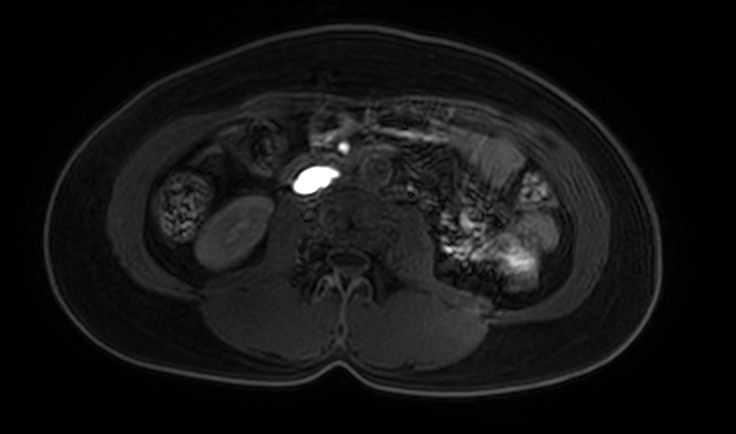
Preoperative liver MRI, hepatobiliary phase (gadoxetate), transverse slice.
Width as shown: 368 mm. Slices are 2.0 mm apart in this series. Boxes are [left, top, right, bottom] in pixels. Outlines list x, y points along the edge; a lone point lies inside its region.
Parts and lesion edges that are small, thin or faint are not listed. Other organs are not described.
The right paraspinal muscle group (erector spinae) lies at [202, 278, 337, 359]. Left paraspinal muscle group (erector spinae): [348, 288, 487, 369].